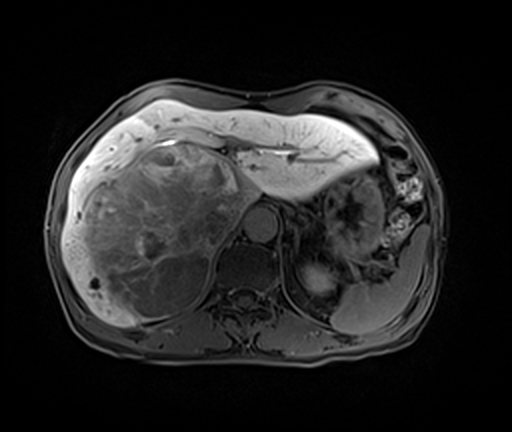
Hepatobiliary-phase MRI of the liver with Gd-EOB-DTPA, transverse slice.
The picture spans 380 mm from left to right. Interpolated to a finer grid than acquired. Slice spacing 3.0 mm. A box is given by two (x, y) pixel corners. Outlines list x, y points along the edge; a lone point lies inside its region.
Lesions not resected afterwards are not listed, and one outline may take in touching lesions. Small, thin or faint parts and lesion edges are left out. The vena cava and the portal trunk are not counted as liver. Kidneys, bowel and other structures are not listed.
The liver lies at (60, 98)-(379, 325). The spleen lies at outline (422, 224) (429, 228) (429, 235) (419, 275) (401, 309) (369, 331) (338, 329) (332, 316) (348, 288) (354, 284) (383, 286). The hepatic lesion is seen at (92, 144)-(241, 319), measuring 138 mm on this slice, darker than the surrounding parenchyma.